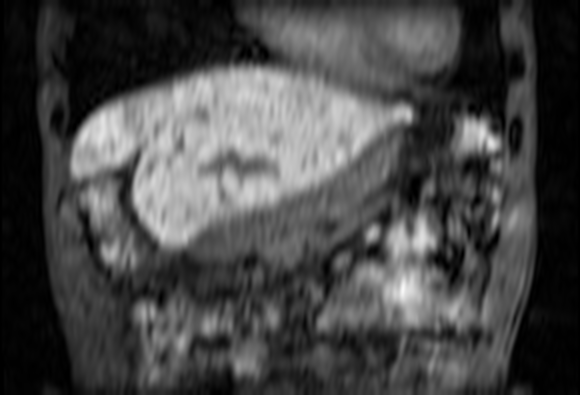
Hepatobiliary-phase MRI of the liver with Gd-EOB-DTPA, coronal reformat.
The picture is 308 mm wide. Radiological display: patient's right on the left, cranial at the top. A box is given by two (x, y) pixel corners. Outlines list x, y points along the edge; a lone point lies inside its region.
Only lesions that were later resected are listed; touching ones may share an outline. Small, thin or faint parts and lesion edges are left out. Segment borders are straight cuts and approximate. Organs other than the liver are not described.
Segment II is seen at (254, 105). Segment III is seen at (178, 188). Segment IV lies at (111, 136).
No lesion that was later resected is cut by this slice.